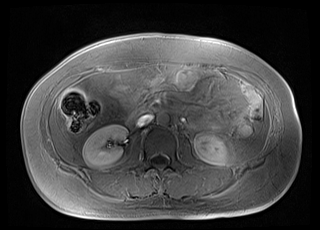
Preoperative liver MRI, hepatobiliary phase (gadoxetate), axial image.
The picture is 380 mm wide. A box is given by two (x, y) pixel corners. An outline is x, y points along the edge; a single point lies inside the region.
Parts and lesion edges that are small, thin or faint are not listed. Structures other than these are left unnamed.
The right back muscle group (paraspinal) is seen at (89, 173)-(155, 197). The left back muscle group (paraspinal) lies at (165, 169)-(231, 198).